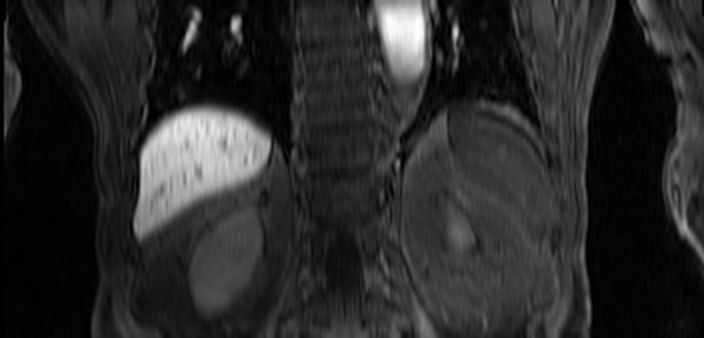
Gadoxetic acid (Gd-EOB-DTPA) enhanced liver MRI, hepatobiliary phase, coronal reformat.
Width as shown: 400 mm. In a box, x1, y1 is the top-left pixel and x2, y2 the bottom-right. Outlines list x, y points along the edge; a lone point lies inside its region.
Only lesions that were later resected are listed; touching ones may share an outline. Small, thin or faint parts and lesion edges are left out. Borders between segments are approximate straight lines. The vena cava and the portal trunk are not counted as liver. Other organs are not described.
Anatomy and findings:
- Liver: outline 177,111 234,111 237,116 252,121 269,138 269,151 263,165 265,172 259,173 250,184 207,194 204,200 187,205 178,216 168,216 160,226 153,228 150,237 137,237 134,217 140,199 142,149 154,128
- Spleen: outline 457,116 488,116 531,143 549,191 549,220 542,226 529,226 510,200 483,189 476,173 462,172 460,159 454,157 450,125
This slice passes through no resected lesion.